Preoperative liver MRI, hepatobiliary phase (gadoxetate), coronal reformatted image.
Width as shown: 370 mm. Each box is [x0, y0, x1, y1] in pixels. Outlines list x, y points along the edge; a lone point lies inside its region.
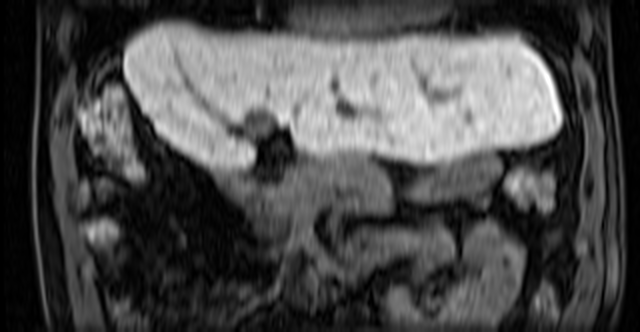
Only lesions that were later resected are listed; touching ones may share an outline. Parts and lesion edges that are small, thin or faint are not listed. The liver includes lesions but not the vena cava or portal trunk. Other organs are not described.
The liver occupies outline 155,21 309,42 386,42 389,36 476,42 512,31 547,68 561,117 552,134 530,144 491,144 454,160 403,160 378,149 307,155 288,118 245,113 225,128 233,140 251,141 249,169 213,170 159,134 132,92 124,53.
No resected lesion lies on this slice.